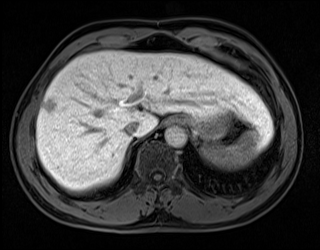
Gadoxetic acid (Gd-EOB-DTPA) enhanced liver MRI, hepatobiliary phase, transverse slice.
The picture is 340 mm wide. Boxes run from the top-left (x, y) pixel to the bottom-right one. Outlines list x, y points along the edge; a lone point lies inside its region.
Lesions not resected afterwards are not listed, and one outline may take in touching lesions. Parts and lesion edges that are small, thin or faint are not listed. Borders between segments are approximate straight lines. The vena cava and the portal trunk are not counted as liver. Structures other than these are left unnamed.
{"liver": "(37, 50) to (272, 189)", "spleen": "(200, 132) to (258, 167)", "lesion": "(41, 97) to (57, 114); located in Couinaud segment VIII; 19 mm across on this slice; darker than the surrounding parenchyma"}